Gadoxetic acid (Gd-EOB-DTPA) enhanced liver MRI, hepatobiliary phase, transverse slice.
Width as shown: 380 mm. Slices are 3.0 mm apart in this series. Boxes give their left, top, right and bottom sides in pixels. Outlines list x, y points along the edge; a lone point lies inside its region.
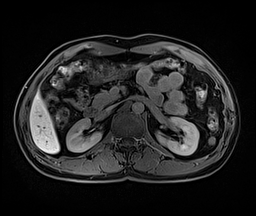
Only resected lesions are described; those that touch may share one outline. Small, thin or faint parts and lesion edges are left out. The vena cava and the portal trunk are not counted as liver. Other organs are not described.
{"liver": "left=30, top=93, right=59, bottom=153", "right paraspinal muscle group (erector spinae)": "left=62, top=150, right=123, bottom=173", "left paraspinal muscle group (erector spinae)": "left=130, top=148, right=191, bottom=173"}
No resected lesion lies on this slice.